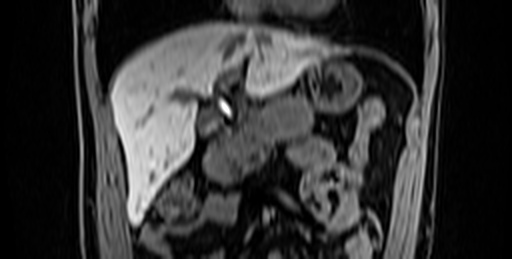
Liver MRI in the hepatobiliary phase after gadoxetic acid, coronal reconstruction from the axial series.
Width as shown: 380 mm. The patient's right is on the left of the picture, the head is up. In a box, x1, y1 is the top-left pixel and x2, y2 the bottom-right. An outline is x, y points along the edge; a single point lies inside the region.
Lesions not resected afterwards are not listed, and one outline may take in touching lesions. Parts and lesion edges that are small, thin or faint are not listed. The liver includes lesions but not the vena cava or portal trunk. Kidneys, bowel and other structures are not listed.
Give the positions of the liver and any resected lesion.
The liver is seen at outline 189,24 278,28 328,40 343,51 320,56 314,64 306,64 290,84 264,96 248,91 247,64 221,72 206,92 179,88 177,99 194,101 197,106 193,148 163,179 135,226 128,213 126,150 114,120 114,82 124,61 138,49.
No lesion that was later resected is cut by this slice.